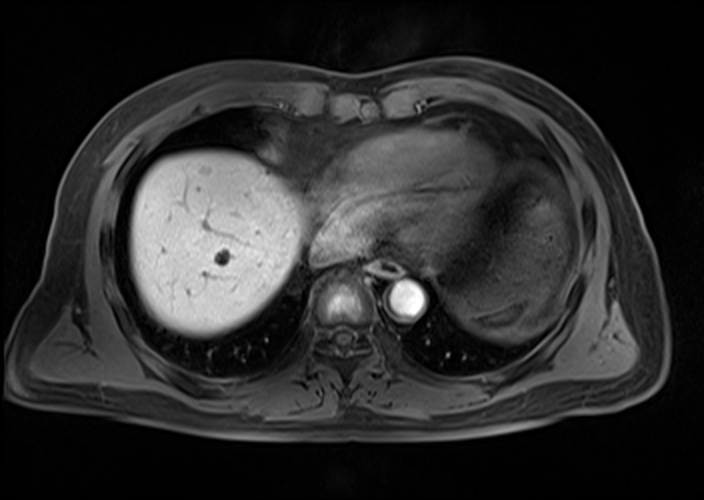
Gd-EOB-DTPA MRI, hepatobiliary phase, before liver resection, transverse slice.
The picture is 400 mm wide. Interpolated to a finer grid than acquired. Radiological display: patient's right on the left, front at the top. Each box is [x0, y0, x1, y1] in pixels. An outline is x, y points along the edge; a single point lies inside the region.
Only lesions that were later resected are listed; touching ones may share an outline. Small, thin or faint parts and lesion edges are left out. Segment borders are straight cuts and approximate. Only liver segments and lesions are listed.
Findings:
- Segment 4: outline 212,150 247,156 285,184 301,212 299,249 284,245 156,169 170,156
- Segment 7: outline 276,274 283,274 281,281 257,309 237,323 209,333 192,333 172,327 160,319 146,301 176,294 203,292 226,284
- Segment 8: outline 154,168 270,238 297,250 289,271 193,293 144,299 132,265 132,202 138,186